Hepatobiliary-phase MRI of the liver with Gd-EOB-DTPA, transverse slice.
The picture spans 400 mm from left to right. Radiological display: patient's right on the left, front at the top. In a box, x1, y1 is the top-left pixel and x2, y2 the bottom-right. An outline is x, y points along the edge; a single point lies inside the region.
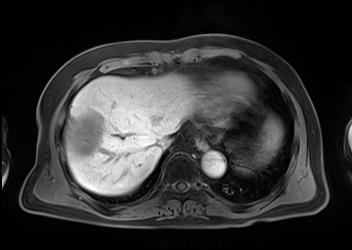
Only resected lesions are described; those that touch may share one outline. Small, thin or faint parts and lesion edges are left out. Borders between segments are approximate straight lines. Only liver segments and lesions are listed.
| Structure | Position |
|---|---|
| segment II (left lateral section, superior) | outline 165,75 182,75 185,78 190,87 190,112 183,117 180,127 176,131 173,133 161,134 151,78 |
| segment IV (left medial section) | outline 104,75 113,75 123,78 150,78 161,135 70,117 71,105 76,94 91,80 |
| segment VII (right posterior section, superior) | outline 154,146 160,149 160,155 157,158 151,172 135,187 126,192 110,194 94,192 84,187 72,172 72,168 75,167 |
| segment VIII (right anterior section, superior) | outline 70,118 160,135 160,136 153,146 72,167 69,164 66,149 67,130 69,127 |
| focal liver lesion | outline 94,114 99,115 102,121 101,141 93,153 89,155 80,155 69,148 67,130 74,120; located in segment VIII with extension into segment IV; measuring 52 mm on this slice; hypointense relative to the liver |